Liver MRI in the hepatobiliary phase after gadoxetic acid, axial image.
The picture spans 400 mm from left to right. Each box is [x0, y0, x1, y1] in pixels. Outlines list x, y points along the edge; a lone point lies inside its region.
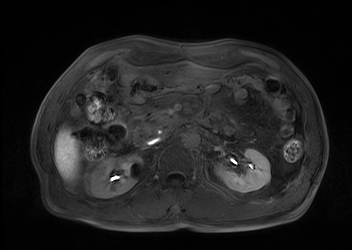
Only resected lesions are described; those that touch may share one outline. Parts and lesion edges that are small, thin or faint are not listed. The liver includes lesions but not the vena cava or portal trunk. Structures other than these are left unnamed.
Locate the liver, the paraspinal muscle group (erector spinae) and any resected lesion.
The liver occupies [56, 132, 76, 179]. The right paraspinal muscle group (erector spinae) lies at (146, 205). The left paraspinal muscle group (erector spinae) lies at (203, 205).